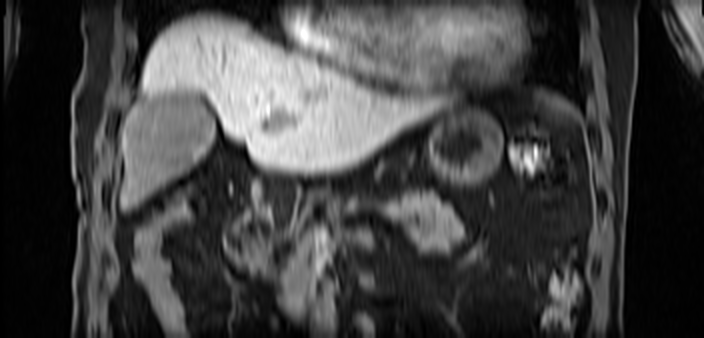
Gadoxetic acid (Gd-EOB-DTPA) enhanced liver MRI, hepatobiliary phase, coronal reformatted image.
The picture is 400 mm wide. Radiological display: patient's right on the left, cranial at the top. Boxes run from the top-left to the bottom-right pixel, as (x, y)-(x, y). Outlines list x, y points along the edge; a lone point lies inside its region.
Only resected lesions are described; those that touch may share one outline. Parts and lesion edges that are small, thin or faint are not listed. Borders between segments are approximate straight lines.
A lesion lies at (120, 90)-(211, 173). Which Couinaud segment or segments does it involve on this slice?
Segments V and VIII.
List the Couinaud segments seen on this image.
Segments II, III, IV, V and VIII.
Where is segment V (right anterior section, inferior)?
(120, 132)-(215, 210).
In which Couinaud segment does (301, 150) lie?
Segment III (left lateral section, inferior).
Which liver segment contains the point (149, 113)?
Segment VIII (right anterior section, superior).